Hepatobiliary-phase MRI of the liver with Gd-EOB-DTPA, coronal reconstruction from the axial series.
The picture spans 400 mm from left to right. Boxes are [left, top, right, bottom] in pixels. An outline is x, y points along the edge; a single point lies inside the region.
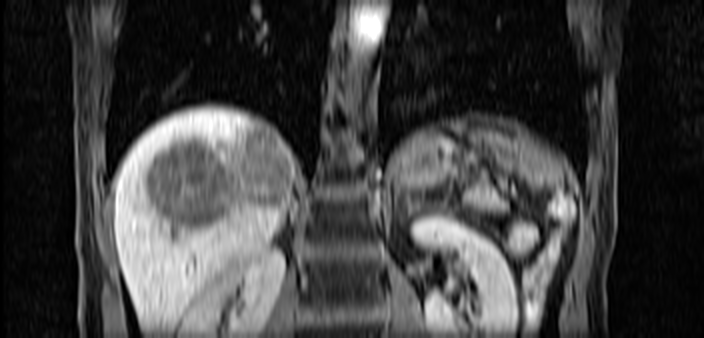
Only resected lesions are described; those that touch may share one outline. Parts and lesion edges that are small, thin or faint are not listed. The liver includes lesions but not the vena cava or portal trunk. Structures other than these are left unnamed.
The liver lies at [114, 106, 295, 337]. The spleen lies at outline 495,132 500,132 503,137 526,137 537,148 546,148 549,162 561,175 561,183 549,184 547,179 542,179 540,184 529,184 526,173 505,163 502,157 496,157 488,141. The focal liver lesion lies at [144, 127, 295, 242], measuring 87 mm on this slice, hypointense to the surrounding liver.